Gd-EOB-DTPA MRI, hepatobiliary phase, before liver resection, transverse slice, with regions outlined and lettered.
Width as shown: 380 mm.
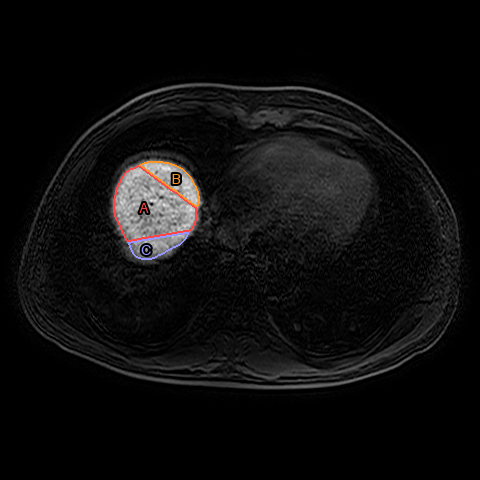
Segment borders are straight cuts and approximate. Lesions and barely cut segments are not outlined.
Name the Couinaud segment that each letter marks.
A: segment VIII
B: segment IV
C: segment VII